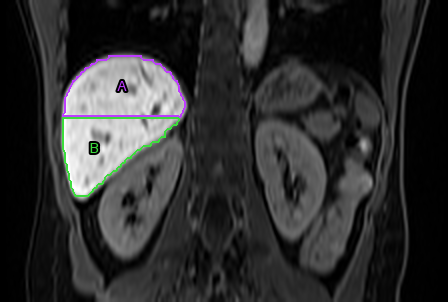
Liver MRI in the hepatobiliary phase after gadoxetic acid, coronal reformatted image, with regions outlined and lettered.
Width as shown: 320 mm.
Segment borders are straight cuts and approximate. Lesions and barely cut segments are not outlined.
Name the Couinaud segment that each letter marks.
A: segment 7
B: segment 6